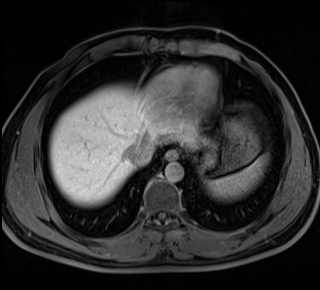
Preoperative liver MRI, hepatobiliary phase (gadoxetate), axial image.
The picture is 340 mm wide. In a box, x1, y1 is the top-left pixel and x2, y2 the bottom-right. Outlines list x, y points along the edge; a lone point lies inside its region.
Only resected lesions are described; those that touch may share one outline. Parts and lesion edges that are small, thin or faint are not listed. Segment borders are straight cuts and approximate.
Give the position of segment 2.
Outline 147,108 148,111 159,121 186,123 192,125 195,132 193,141 191,143 184,143 176,139 170,139 163,143 150,144.
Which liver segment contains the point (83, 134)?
Segment 8.
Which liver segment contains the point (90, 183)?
Segment 7.
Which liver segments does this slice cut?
Segments 2, 4, 7 and 8.
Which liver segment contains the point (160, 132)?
Segment 2.